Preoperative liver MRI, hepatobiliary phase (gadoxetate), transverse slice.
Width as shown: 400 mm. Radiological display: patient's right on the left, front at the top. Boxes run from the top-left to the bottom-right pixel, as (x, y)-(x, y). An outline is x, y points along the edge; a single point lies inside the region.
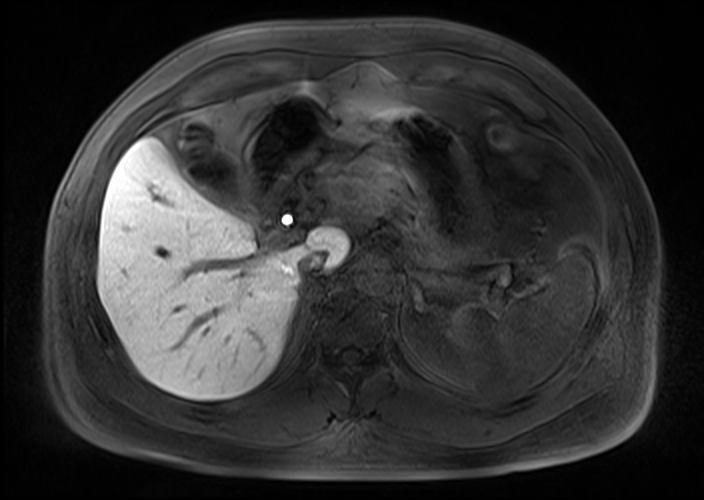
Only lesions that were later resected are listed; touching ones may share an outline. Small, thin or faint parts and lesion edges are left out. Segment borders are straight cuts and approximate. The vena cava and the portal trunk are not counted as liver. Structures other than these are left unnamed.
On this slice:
- Liver: box (96, 136)-(349, 401) and point (360, 111)
- Spleen: outline (572, 252) (591, 266) (591, 303) (583, 323) (549, 371) (521, 387) (496, 389) (488, 381) (496, 367) (496, 350) (487, 339) (464, 333) (464, 318) (471, 316) (501, 326) (512, 308) (542, 295) (552, 281) (554, 268)
No lesion that was later resected is cut by this slice.